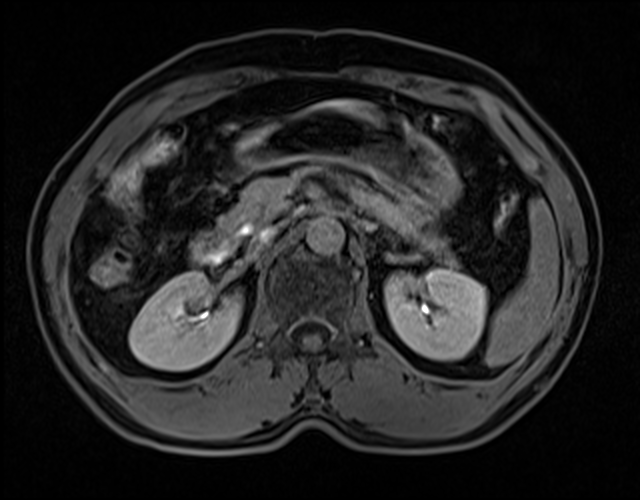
Gadoxetic acid (Gd-EOB-DTPA) enhanced liver MRI, hepatobiliary phase, axial slice.
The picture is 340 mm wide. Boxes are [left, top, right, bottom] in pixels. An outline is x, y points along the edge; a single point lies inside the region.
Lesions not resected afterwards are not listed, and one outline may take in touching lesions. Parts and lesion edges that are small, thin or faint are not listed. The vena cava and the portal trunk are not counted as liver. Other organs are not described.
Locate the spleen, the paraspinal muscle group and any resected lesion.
The spleen occupies outline 534,200 539,200 547,210 557,242 553,303 533,341 521,353 503,363 490,363 490,324 528,279 530,252 534,251. The right paraspinal muscle group lies at [134, 358, 309, 437]. The left paraspinal muscle group is seen at [318, 362, 487, 435].
No resected lesion lies on this slice.